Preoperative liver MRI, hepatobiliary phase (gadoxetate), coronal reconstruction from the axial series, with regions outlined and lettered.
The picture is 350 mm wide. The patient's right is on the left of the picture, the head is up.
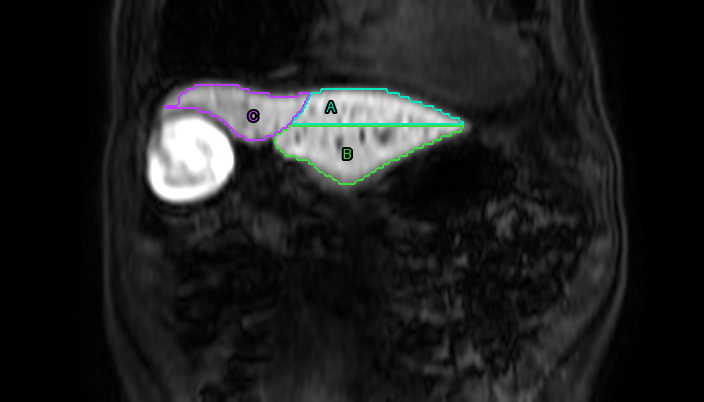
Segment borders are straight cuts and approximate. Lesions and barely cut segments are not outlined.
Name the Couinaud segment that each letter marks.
A: Couinaud segment II
B: Couinaud segment III
C: Couinaud segment IV